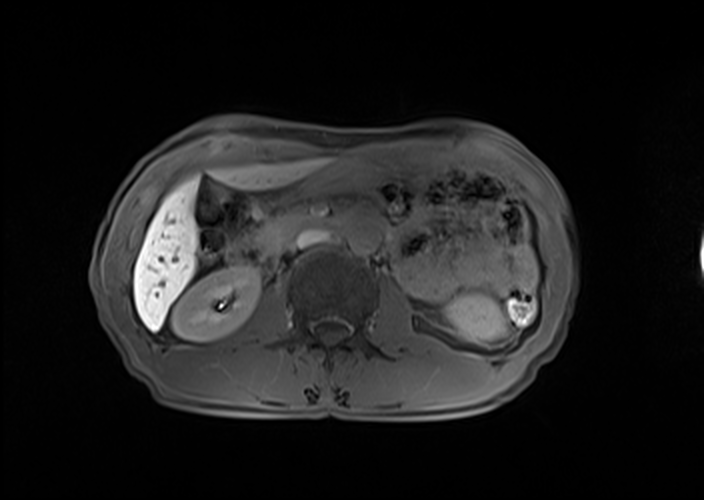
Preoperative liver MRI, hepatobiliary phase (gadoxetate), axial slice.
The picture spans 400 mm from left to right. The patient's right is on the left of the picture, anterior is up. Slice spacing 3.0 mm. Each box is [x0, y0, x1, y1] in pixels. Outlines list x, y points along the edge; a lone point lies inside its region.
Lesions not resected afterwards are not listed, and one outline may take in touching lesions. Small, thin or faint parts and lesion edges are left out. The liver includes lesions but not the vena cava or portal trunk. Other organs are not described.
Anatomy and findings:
- Liver: box [134, 168, 201, 331] and outline 316,156 339,157 324,163 323,167 308,171 301,179 278,183 271,187 260,187 259,189 240,189 229,183 218,181 214,177 216,170 220,168 281,166 288,162 297,162 306,158 315,158
- Right paraspinal muscle group (erector spinae): [168, 350, 321, 405]
- Left paraspinal muscle group (erector spinae): [332, 352, 485, 405]
No resected lesion lies on this slice.